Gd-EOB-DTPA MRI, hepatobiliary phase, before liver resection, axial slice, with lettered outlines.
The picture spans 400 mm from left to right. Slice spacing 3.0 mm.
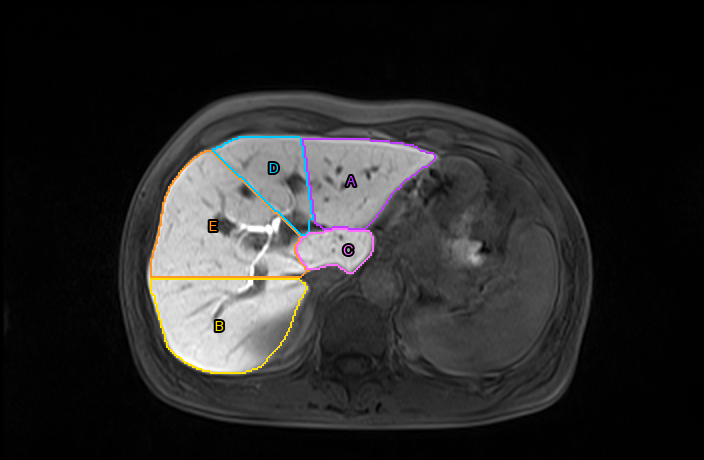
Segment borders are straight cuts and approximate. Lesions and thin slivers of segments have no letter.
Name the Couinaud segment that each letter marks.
A: segment III
B: segment VII
C: segment I
D: segment IV
E: segment VIII